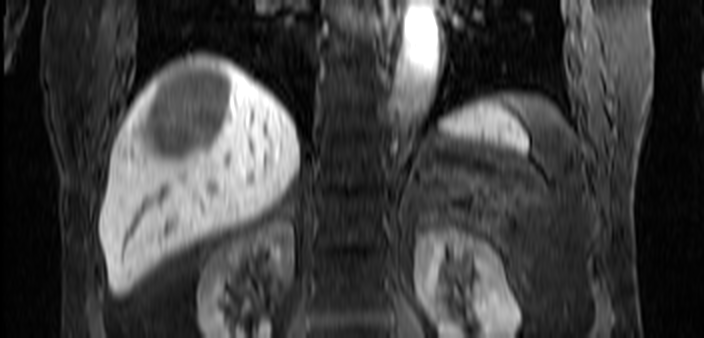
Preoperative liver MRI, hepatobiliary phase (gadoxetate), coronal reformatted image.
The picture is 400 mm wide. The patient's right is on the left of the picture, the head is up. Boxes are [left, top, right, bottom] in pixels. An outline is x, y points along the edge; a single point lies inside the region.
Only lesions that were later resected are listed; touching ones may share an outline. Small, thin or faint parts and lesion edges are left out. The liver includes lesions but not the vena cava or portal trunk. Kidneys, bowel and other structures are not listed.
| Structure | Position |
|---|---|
| liver | outline 179,53 222,53 244,69 249,83 259,85 293,122 299,162 283,194 250,216 248,226 223,226 218,237 197,237 187,244 185,252 151,268 128,295 111,295 100,223 114,138 144,85 158,77 156,70 163,63 178,63 and outline 471,100 500,100 509,114 521,122 527,146 459,147 454,136 440,130 442,117 458,111 461,106 468,106 |
| spleen | outline 477,148 510,148 520,158 527,159 523,167 533,178 523,179 520,173 515,173 512,179 497,179 494,173 487,173 484,168 469,168 469,164 478,162 |
| liver lesion | outline 195,63 222,63 225,72 231,75 231,98 223,117 223,130 215,133 212,147 199,147 193,157 150,157 142,133 144,117 150,109 160,75 192,69; longest diameter 67 mm here; hypointense to the surrounding liver |